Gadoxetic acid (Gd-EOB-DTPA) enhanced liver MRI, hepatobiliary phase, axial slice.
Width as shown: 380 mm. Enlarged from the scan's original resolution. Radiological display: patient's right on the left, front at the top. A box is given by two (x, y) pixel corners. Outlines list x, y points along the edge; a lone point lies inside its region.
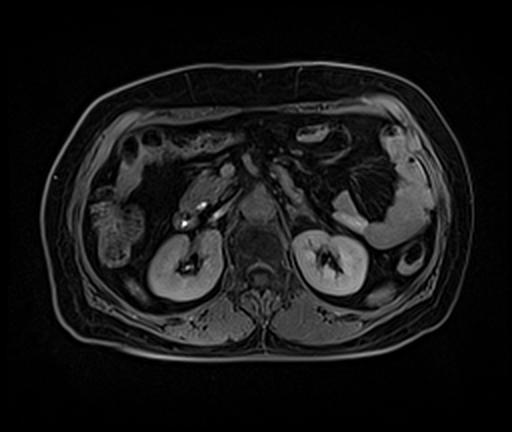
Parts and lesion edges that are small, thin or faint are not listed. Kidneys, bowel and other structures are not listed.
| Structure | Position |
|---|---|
| spleen | (366, 286)-(395, 305) |
| right paraspinal muscle group (erector spinae) | (168, 302)-(253, 343) |
| left paraspinal muscle group (erector spinae) | (266, 298)-(361, 343) |